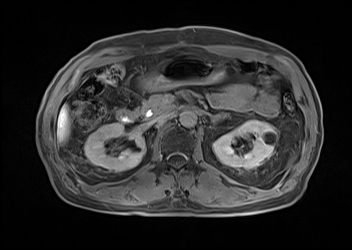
Hepatobiliary-phase MRI of the liver with Gd-EOB-DTPA, axial slice.
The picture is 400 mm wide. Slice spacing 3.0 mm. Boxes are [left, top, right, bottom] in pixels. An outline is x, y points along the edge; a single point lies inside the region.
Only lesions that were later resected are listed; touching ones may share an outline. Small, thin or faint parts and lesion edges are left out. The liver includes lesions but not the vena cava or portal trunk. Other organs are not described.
The liver is seen at outline 64,104 65,104 67,107 67,117 68,118 68,135 67,136 66,140 65,140 63,142 62,142 59,144 58,144 57,143 57,127 58,126 58,118 59,117 59,114 61,111 61,109 62,108 62,107. The right paraspinal muscle group lies at outline 146,175 153,175 156,185 161,184 158,180 160,176 169,175 174,187 171,191 164,191 163,199 150,203 139,202 132,195 132,202 116,202 103,198 99,193 107,189 125,188. The left paraspinal muscle group occupies outline 204,174 221,180 226,188 244,190 248,196 241,202 229,205 220,205 213,198 209,204 191,200 190,191 182,189 181,178 183,175 194,176 196,187 199,177.